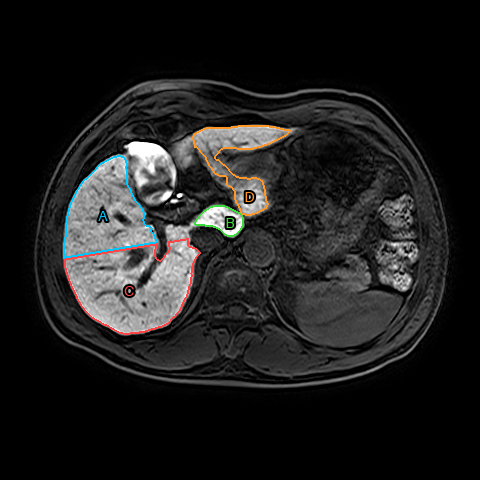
Gadoxetic acid (Gd-EOB-DTPA) enhanced liver MRI, hepatobiliary phase, axial slice, with lettered outlines.
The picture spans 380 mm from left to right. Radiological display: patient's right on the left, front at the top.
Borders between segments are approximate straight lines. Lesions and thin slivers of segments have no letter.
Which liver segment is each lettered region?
A: segment 5
B: segment 1
C: segment 6
D: segment 3